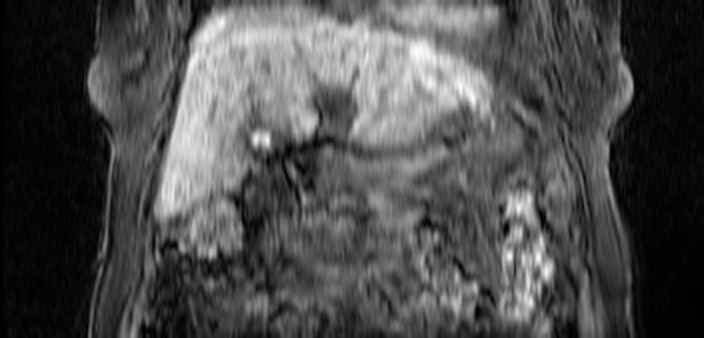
Gd-EOB-DTPA MRI, hepatobiliary phase, before liver resection, coronal reconstruction from the axial series.
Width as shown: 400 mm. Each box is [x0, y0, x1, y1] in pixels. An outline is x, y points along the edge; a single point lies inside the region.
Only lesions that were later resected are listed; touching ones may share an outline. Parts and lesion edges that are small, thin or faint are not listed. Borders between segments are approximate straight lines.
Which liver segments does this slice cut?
Couinaud segments II, III, IV, V and VIII.
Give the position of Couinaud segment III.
[340, 95, 491, 152].
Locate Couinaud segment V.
[158, 116, 251, 221].
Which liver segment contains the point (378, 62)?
Couinaud segment II.